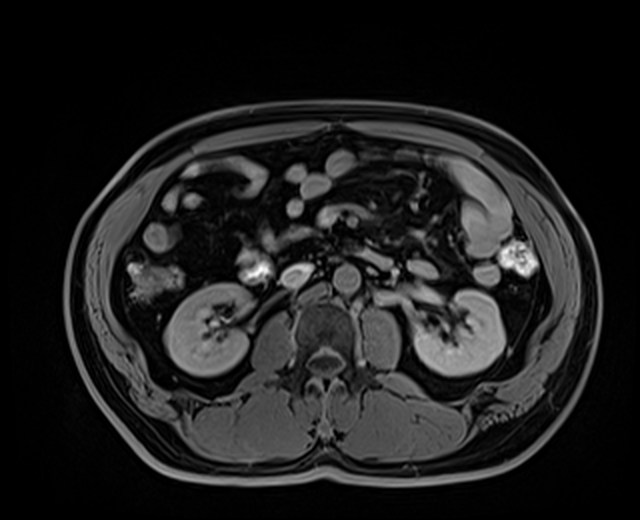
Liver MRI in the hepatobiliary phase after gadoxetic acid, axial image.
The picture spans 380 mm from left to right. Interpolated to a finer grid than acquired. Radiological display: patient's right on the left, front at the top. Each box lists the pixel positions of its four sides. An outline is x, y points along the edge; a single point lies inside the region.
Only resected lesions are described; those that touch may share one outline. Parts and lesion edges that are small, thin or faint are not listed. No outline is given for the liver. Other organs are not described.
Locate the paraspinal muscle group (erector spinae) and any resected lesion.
The right paraspinal muscle group (erector spinae) is seen at left=192, top=386, right=317, bottom=459. The left paraspinal muscle group (erector spinae) is seen at left=332, top=390, right=465, bottom=457.